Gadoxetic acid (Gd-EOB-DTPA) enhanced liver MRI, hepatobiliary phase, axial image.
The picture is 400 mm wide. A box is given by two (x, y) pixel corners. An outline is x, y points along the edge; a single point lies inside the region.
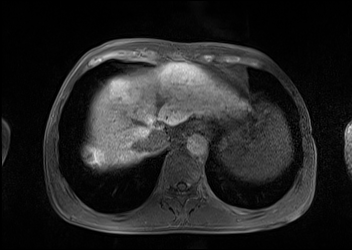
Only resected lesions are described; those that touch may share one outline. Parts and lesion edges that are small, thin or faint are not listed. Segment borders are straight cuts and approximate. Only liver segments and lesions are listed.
Segment II is seen at (186, 91). Segment IV lies at (138, 95). Segment VII lies at (111, 159). Segment VIII lies at (109, 128).